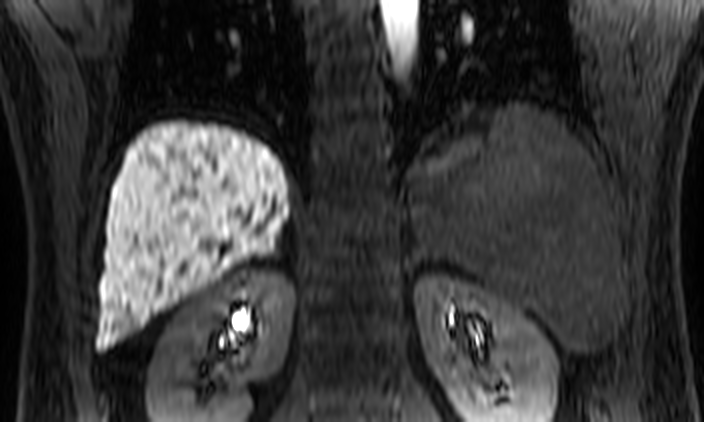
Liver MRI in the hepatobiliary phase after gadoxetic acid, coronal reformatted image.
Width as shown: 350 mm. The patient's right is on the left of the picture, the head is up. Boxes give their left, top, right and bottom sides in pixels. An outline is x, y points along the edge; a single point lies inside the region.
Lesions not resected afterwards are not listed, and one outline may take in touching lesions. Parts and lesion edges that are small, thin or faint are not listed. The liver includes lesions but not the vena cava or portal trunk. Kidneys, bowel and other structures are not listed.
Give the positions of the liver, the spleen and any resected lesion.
The liver lies at left=94, top=125, right=291, bottom=353. The spleen is seen at left=414, top=104, right=617, bottom=353.
This slice passes through no resected lesion.